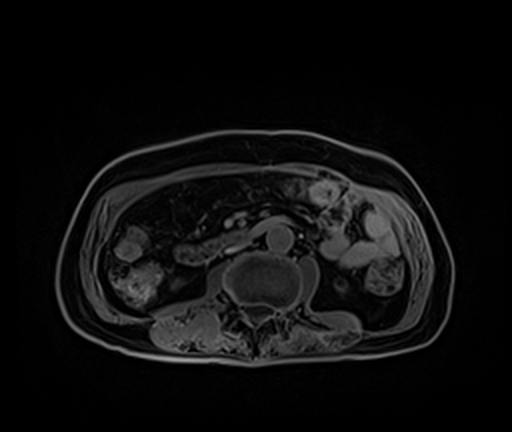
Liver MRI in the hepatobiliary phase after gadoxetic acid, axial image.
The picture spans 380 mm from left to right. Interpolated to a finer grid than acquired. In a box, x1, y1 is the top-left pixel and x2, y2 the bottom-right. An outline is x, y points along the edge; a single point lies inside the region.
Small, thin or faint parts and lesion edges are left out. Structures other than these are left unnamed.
{"right paraspinal musculature": "x1=150 y1=308 x2=247 y2=351", "left paraspinal musculature": "x1=262 y1=326 x2=353 y2=355"}